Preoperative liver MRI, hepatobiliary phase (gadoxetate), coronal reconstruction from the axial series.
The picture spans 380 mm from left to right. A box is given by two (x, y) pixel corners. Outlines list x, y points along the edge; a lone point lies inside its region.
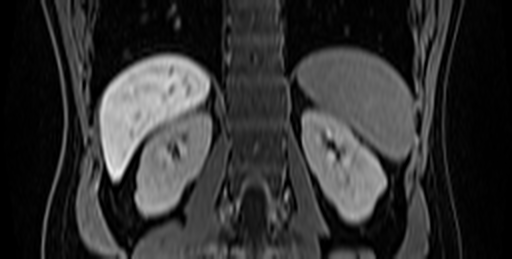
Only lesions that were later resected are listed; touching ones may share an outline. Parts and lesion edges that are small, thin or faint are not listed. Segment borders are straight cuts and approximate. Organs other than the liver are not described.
Segment VI (right posterior section, inferior) occupies outline (103, 101) (199, 101) (199, 104) (195, 108) (189, 108) (187, 112) (181, 112) (179, 116) (173, 116) (171, 120) (163, 120) (161, 124) (149, 128) (145, 136) (137, 142) (121, 176) (113, 177) (106, 164) (102, 144) (100, 110). Segment VII (right posterior section, superior): (104, 57)-(209, 100).